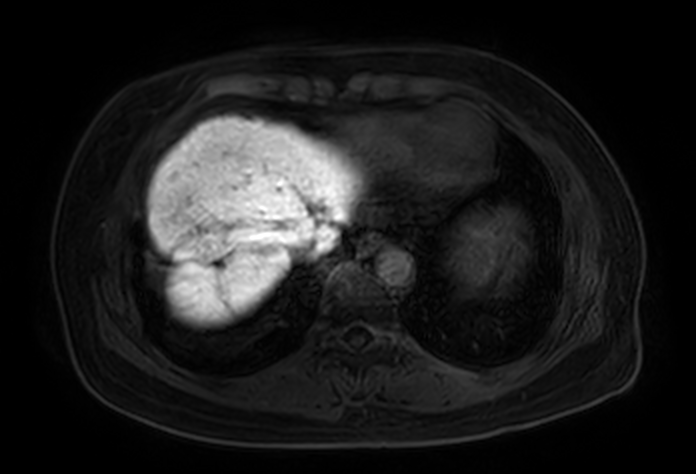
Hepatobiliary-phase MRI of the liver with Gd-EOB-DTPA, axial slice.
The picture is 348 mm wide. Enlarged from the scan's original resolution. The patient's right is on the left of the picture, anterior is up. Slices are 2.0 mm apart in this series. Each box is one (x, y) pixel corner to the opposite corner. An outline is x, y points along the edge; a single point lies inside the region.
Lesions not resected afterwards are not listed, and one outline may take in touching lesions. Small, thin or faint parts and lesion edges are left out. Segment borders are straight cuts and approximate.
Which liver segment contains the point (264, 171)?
Couinaud segment IV.
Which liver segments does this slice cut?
Couinaud segments I, II, IV, VII and VIII.
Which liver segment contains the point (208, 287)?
Couinaud segment VII.